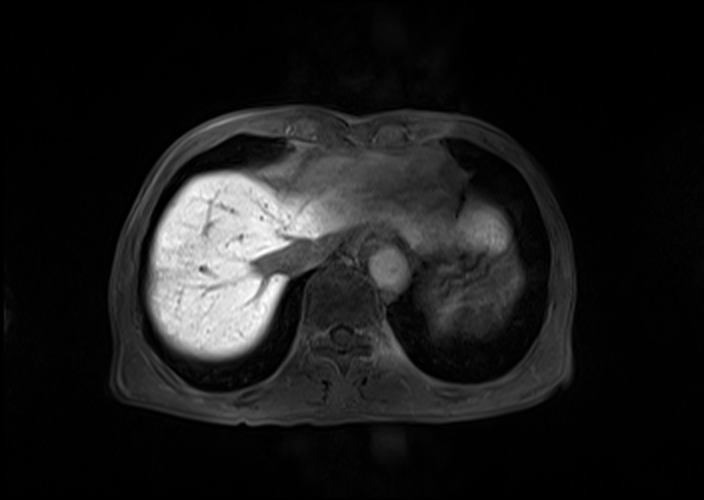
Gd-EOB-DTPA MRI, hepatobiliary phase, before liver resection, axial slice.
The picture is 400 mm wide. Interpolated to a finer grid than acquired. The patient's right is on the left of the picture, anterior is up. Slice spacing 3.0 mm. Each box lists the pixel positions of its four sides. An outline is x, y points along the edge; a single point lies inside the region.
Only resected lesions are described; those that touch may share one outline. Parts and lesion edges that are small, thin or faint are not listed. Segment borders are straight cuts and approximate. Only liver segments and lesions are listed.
{"segment II": "outline (320, 200) (349, 202) (364, 210) (379, 210) (382, 206) (397, 208) (421, 234) (421, 241) (417, 247) (410, 247) (381, 221) (348, 223) (341, 229) (331, 233) (324, 231) (314, 237) (314, 204)", "segment IV": "outline (218, 172) (239, 172) (263, 182) (282, 196) (313, 202) (313, 239) (284, 241) (196, 183) (198, 178)", "segment VII": "outline (270, 266) (279, 266) (285, 274) (271, 311) (253, 341) (233, 355) (190, 351) (168, 341) (158, 329) (150, 305) (152, 292)", "segment VIII": "outline (188, 182) (195, 182) (280, 240) (289, 242) (291, 245) (277, 252) (279, 265) (182, 283) (150, 293) (148, 260) (154, 230) (162, 212)"}